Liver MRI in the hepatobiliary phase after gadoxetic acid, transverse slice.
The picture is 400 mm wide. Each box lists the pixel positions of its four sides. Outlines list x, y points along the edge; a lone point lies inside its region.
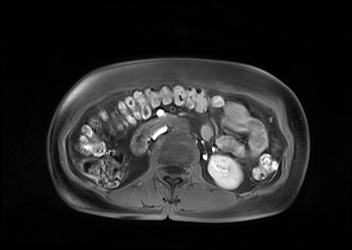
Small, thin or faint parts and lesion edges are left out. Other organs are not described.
{"right back muscle group (paraspinal)": "(150, 194)", "left back muscle group (paraspinal)": "(197, 197)"}